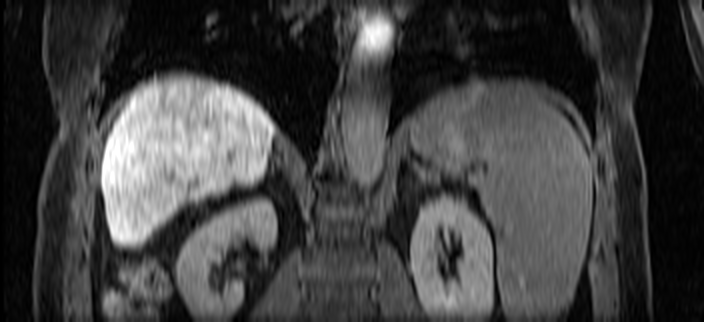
Hepatobiliary-phase MRI of the liver with Gd-EOB-DTPA, coronal reconstruction from the axial series.
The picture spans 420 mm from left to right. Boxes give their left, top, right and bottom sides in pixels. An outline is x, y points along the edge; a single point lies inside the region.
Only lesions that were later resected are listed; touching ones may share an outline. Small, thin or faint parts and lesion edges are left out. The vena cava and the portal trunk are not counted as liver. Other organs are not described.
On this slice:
- Liver: outline (156, 81) (231, 86) (241, 96) (257, 101) (273, 127) (265, 174) (260, 180) (233, 180) (228, 190) (217, 190) (214, 195) (183, 200) (171, 220) (151, 230) (142, 246) (115, 246) (110, 240) (100, 184) (104, 147) (118, 112) (128, 104) (128, 96) (154, 86)
- Spleen: outline (498, 81) (535, 86) (583, 147) (583, 250) (569, 278) (571, 295) (553, 321) (504, 315) (500, 227) (484, 199) (488, 162) (472, 154) (472, 132) (462, 120) (428, 119) (442, 96)
- Focal liver lesion: outline (172, 81) (193, 81) (191, 104) (182, 105) (180, 110) (163, 110) (164, 96) (168, 94); longest diameter 25 mm here